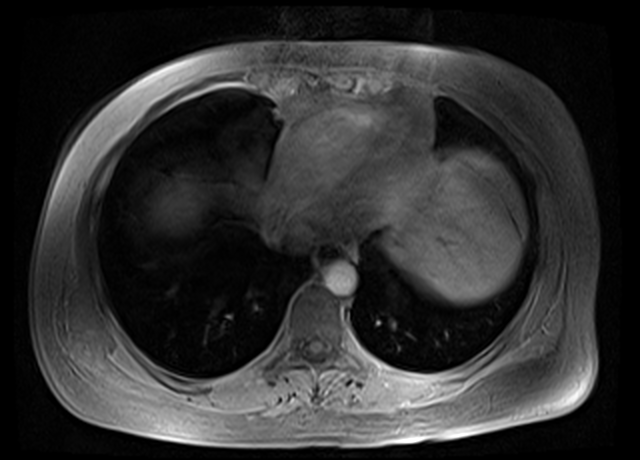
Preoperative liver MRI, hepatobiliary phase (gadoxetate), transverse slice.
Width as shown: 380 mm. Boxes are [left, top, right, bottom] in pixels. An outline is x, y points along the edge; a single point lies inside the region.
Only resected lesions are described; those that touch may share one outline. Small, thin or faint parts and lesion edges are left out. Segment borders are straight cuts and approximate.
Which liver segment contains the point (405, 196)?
Segment II (left lateral section, superior).
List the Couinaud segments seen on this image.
Segment II.